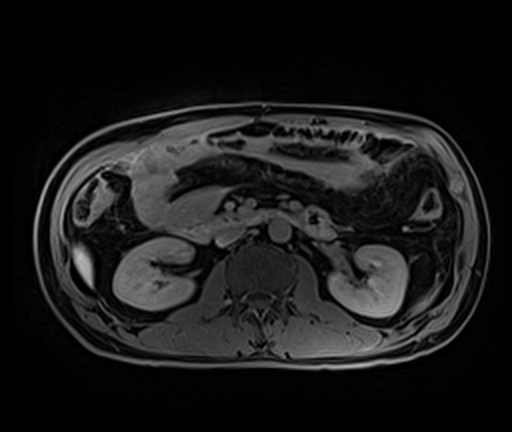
Liver MRI in the hepatobiliary phase after gadoxetic acid, axial slice.
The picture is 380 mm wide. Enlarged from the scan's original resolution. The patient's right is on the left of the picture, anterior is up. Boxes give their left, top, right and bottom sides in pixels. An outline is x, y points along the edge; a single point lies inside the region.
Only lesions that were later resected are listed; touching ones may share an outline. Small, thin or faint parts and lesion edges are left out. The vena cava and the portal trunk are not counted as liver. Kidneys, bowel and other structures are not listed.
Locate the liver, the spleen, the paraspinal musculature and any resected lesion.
Liver: outline (76, 252) (83, 252) (89, 258) (89, 263) (91, 264) (91, 283) (88, 283) (84, 279) (84, 276) (80, 273) (80, 270) (76, 265). The spleen lies at outline (422, 296) (429, 296) (431, 298) (431, 303) (417, 315) (412, 315) (410, 313) (412, 306). The right paraspinal musculature is seen at outline (220, 318) (229, 318) (232, 330) (242, 322) (255, 326) (255, 339) (247, 340) (253, 348) (251, 355) (242, 355) (241, 351) (236, 351) (235, 355) (182, 353) (150, 347) (138, 339) (138, 332) (152, 326) (205, 326). The left paraspinal musculature is seen at outline (290, 316) (303, 318) (310, 324) (367, 326) (381, 334) (381, 341) (369, 349) (341, 355) (292, 357) (286, 353) (282, 357) (272, 351) (262, 326) (276, 320) (285, 324).
This slice passes through no resected lesion.